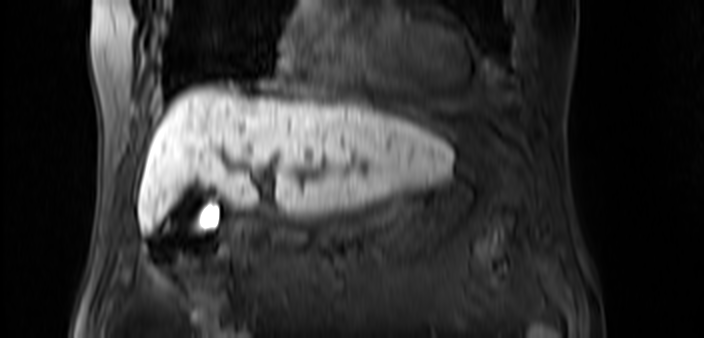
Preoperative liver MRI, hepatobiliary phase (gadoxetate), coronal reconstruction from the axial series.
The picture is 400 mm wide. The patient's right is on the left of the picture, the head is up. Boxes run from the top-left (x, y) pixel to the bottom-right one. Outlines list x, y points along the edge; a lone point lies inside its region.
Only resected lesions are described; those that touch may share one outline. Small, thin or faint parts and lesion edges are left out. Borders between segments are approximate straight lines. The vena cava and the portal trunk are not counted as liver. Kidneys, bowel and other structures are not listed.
{"liver": "(138, 90) to (455, 237)"}
No resected lesion lies on this slice.